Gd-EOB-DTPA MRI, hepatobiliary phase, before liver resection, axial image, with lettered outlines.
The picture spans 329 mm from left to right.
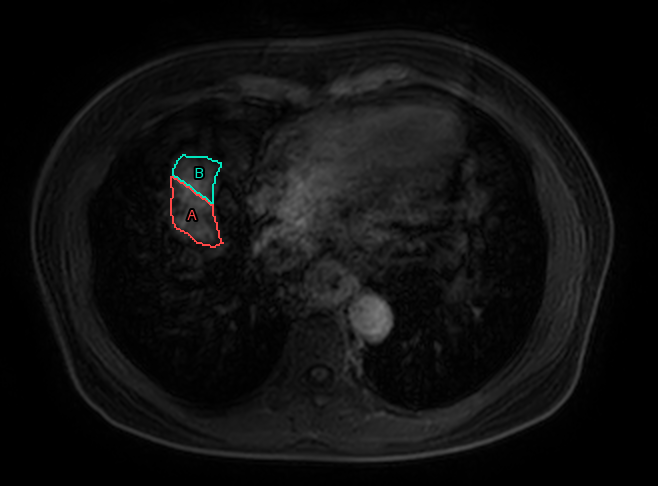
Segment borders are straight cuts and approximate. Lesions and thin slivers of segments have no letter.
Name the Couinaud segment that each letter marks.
A: segment VIII
B: segment IV